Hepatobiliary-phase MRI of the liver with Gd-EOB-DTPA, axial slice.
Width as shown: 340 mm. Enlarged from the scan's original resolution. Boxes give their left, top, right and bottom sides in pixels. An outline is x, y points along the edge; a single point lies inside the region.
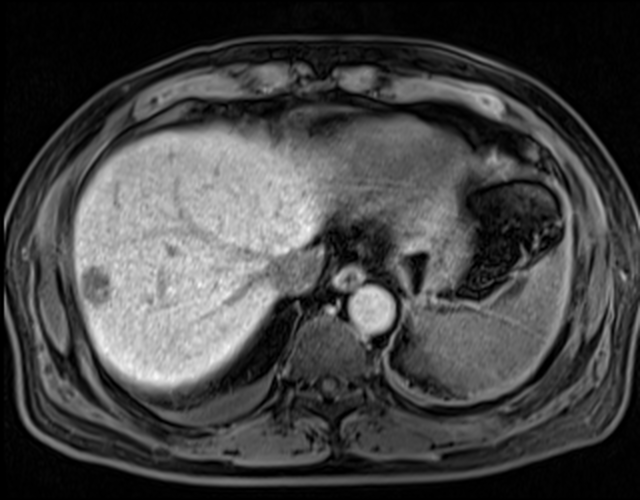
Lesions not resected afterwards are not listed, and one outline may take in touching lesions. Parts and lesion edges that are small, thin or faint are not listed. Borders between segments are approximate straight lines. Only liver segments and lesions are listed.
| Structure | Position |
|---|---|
| segment 2 | outline (268, 144) (311, 160) (323, 172) (325, 203) (317, 227) (307, 241) (291, 249) (286, 241) and point (440, 215) |
| segment 4 | outline (208, 128) (221, 128) (244, 138) (267, 142) (287, 251) (262, 261) (198, 227) (139, 185) (104, 169) (112, 156) (148, 136) |
| segment 7 | outline (248, 278) (257, 278) (273, 292) (265, 313) (227, 359) (197, 379) (177, 385) (140, 383) (116, 369) (96, 347) (80, 293) (80, 286) (84, 284) |
| segment 8 | outline (102, 168) (139, 186) (208, 234) (265, 262) (263, 269) (257, 277) (247, 279) (80, 285) (74, 255) (76, 218) (86, 190) |
| liver lesion | outline (90, 266) (105, 268) (115, 286) (111, 303) (107, 309) (94, 307) (93, 303) (86, 301) (80, 291) (80, 276); lying in segments 7 and 8; longest diameter 25 mm here; darker than the surrounding parenchyma |